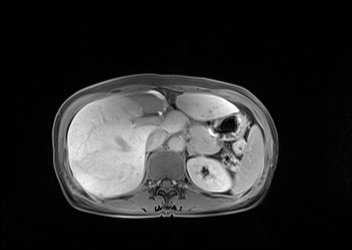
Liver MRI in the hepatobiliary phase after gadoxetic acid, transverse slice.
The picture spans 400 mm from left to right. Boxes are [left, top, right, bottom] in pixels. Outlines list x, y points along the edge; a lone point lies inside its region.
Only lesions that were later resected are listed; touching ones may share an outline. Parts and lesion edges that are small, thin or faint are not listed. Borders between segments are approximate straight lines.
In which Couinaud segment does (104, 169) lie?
Segment VI.
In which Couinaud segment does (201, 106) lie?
Segment III.
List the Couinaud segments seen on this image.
Segments I, III, V and VI.